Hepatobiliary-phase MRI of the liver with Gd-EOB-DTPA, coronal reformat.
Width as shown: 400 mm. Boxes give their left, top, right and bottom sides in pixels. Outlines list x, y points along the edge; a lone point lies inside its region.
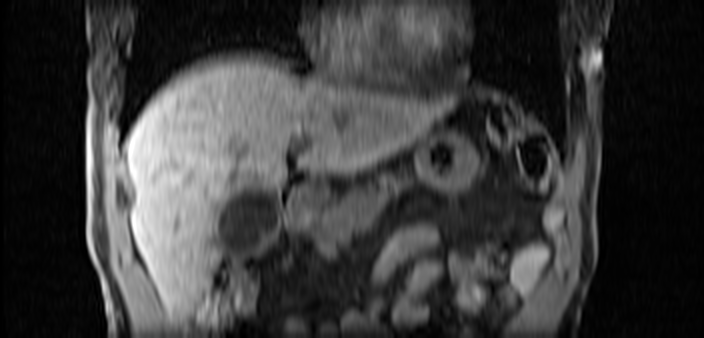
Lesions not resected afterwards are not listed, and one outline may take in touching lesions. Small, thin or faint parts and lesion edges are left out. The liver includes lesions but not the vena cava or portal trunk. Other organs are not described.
Liver: outline (207, 53) (274, 53) (297, 59) (277, 64) (293, 79) (326, 79) (339, 90) (374, 90) (415, 100) (450, 95) (453, 104) (422, 136) (352, 173) (301, 168) (298, 159) (310, 151) (314, 138) (295, 136) (283, 154) (280, 184) (237, 189) (219, 207) (211, 239) (219, 262) (189, 326) (172, 326) (134, 236) (136, 186) (128, 143) (154, 96).
No resected lesion lies on this slice.